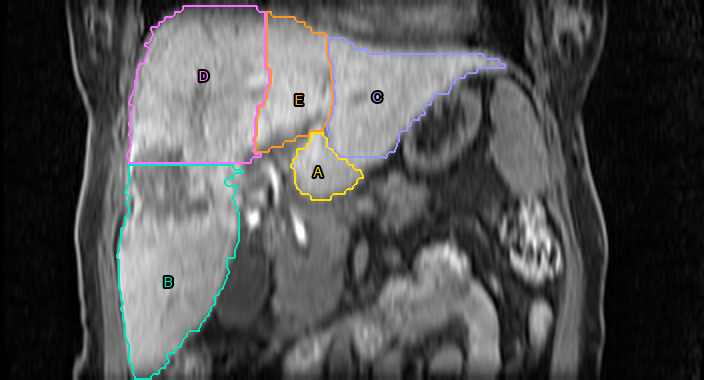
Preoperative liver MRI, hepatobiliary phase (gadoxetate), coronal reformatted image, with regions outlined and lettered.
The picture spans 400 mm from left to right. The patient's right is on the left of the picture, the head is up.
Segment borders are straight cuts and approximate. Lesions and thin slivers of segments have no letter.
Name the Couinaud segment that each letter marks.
A: segment 1
B: segment 5
C: segment 2
D: segment 8
E: segment 4